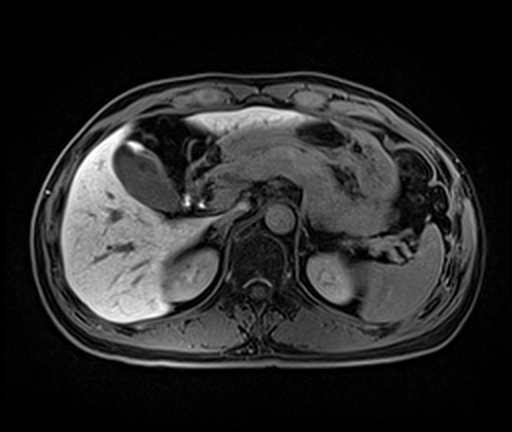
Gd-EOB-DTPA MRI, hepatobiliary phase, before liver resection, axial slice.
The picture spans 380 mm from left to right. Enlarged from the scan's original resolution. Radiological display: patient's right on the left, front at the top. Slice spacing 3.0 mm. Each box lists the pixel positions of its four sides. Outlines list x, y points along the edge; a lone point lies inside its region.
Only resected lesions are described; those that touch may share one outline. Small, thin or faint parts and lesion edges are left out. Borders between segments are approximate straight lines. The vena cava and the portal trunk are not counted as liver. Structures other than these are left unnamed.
Liver: outline (122, 128) (127, 128) (127, 131) (111, 154) (111, 167) (123, 189) (140, 204) (153, 210) (164, 222) (207, 222) (193, 241) (174, 251) (163, 262) (161, 295) (167, 304) (167, 311) (161, 315) (135, 321) (112, 321) (88, 307) (76, 295) (66, 279) (62, 251) (62, 222) (74, 176) (86, 156) (108, 136) and outline (252, 106) (263, 106) (264, 108) (275, 108) (276, 110) (289, 110) (290, 112) (299, 114) (303, 119) (301, 121) (290, 121) (289, 123) (264, 123) (263, 125) (234, 127) (233, 129) (224, 129) (223, 131) (208, 129) (199, 123) (194, 123) (190, 119) (196, 114) (205, 114) (206, 112) (233, 112) (234, 110) (251, 108). Spleen: outline (428, 224) (433, 224) (443, 238) (443, 263) (429, 293) (413, 311) (403, 317) (389, 321) (364, 319) (360, 315) (364, 309) (366, 295) (366, 278) (362, 264) (407, 264) (416, 257).
No resected lesion lies on this slice.